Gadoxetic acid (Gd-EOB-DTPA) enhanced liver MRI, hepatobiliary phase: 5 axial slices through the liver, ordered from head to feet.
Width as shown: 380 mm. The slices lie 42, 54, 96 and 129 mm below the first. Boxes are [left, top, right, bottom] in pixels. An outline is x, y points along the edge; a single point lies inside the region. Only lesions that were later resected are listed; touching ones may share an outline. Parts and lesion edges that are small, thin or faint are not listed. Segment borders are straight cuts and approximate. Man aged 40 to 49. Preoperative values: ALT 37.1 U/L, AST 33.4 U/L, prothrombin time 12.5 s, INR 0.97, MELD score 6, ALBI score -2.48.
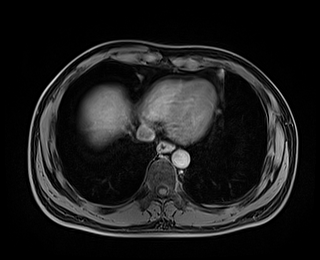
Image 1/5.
Seen here: segments IV and VIII.
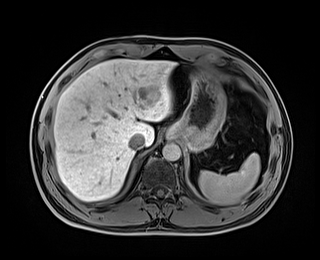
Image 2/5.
Seen here: segments I, II, IV, VII and VIII. Liver lesion at [138, 84, 161, 110], located in segment II, longest diameter 35 mm here.
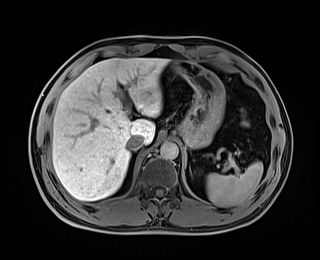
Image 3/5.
Seen here: segments I, III, IV, VII and VIII. Liver lesion at [134, 86, 160, 106], in segment III, 32 mm across on this slice.
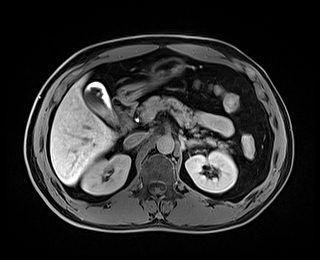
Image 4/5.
Seen here: segments V and VI.
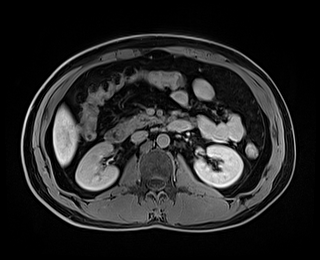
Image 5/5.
Seen here: the liver.
Overall: liver lesion in segment II, partly also segment III, up to 35 mm across; later resected. Pathology after resection: hepatocellular carcinoma. Non-tumoral liver on pathology: fibrosis or cirrhosis.
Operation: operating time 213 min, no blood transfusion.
Outcome: no grade B/C post-hepatectomy liver failure.